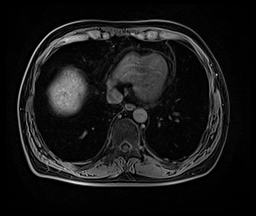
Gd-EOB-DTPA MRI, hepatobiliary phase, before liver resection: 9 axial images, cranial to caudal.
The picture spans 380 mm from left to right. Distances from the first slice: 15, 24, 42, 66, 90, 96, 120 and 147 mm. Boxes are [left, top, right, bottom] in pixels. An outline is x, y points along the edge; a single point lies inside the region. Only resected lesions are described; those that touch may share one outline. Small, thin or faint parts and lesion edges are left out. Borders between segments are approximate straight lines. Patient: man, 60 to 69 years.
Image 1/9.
Shows segments IV and VIII.
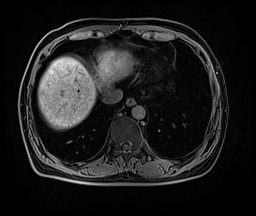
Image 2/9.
Shows segments II, IV, VII and VIII. Liver lesion at [110, 52, 131, 74], lying in segment II, 38 mm across on this slice.
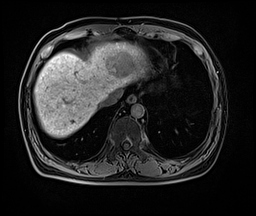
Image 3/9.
Shows segments II, IV, VII and VIII. Liver lesion at [103, 52, 133, 77], in segment II, longest diameter 47 mm here, darker than the surrounding parenchyma.
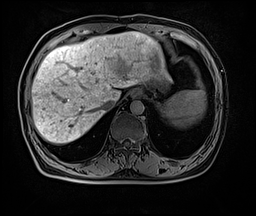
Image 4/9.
Shows segments I, II, IV, VII and VIII. Liver lesion at [109, 61, 131, 75], in segment II, 35 mm across on this slice.
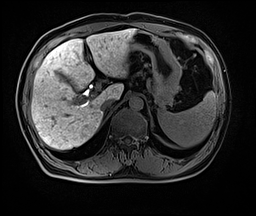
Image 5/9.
Shows segments I, III, IV, V and VI.
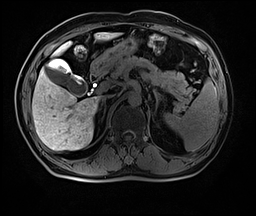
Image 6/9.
Shows segments III, IV, V and VI.
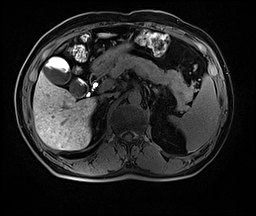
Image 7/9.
Shows segments III, V and VI.
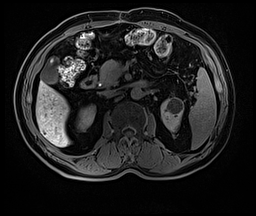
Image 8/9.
Shows segments V and VI.
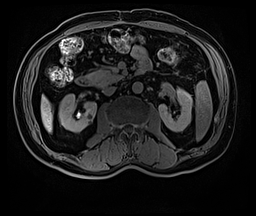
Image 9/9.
Shows the liver.
Summary: liver lesion in segment II, up to 47 mm across; later resected. Pathology result on record: hepatocellular carcinoma. Non-tumoral liver on pathology: fibrosis or cirrhosis.